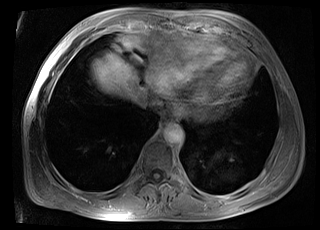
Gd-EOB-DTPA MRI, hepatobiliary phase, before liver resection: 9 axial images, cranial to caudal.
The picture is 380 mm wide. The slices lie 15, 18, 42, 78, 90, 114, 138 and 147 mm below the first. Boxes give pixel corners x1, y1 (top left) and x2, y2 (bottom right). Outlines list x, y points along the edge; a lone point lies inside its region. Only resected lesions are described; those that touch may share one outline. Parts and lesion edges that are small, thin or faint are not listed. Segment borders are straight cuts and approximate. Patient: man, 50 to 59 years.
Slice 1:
Shows segments IV and VIII.
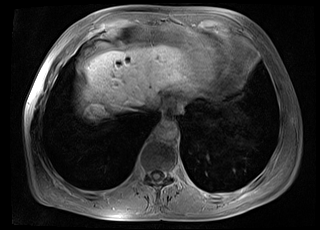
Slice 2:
Shows segments II, IV, VII and VIII. Lesion at x1=82 y1=102 x2=112 y2=124, located in segment VII, measuring 38 mm on this slice.
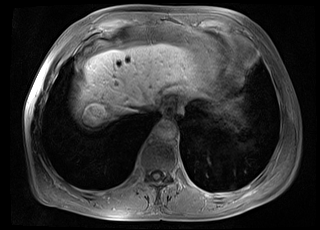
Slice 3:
Shows segments II, IV, VII and VIII. Lesion at x1=81 y1=101 x2=111 y2=128, lying in segment VII, 40 mm across on this slice.
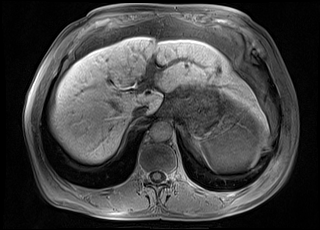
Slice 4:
Shows segments I, III, IV, VII and VIII.
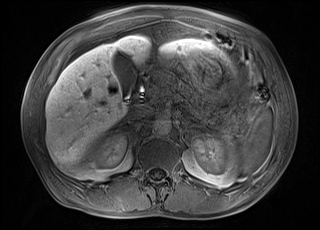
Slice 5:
Shows segments III, IV, V and VI.
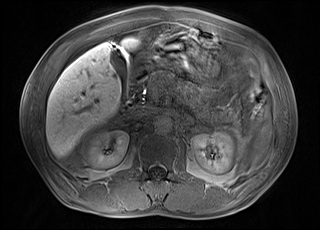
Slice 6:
Shows segments IV, V and VI.
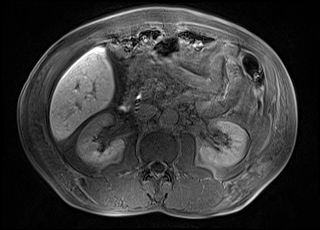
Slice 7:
Shows segments V and VI.
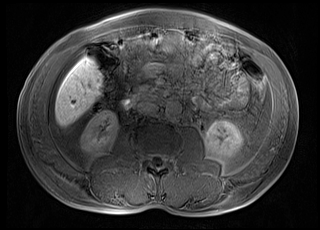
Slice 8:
Shows segments V and VI.
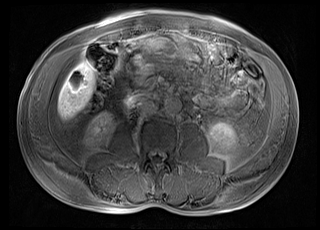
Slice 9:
Shows the liver.
Overall: lesion in segment VII, up to 40 mm across; later resected. Pathology result on record: hepatocellular carcinoma. Non-tumoral liver on pathology: hepatitis.